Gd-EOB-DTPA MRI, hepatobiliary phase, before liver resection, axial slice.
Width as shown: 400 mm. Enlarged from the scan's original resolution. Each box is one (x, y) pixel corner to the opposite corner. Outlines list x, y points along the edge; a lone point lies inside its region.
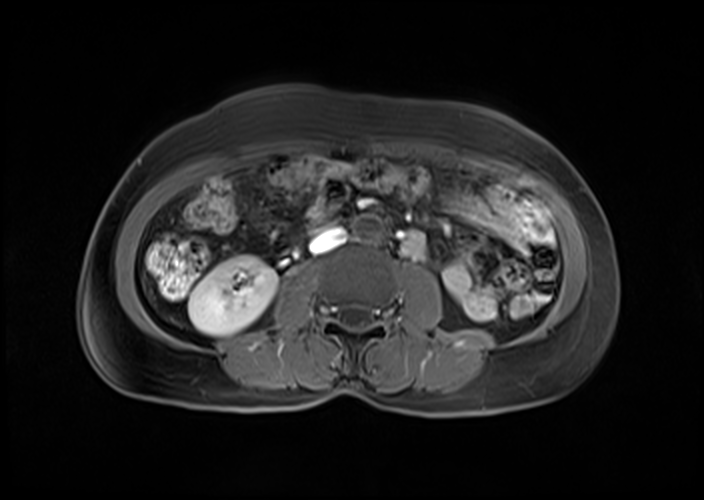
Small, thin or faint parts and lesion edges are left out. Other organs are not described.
{"right back muscle group (paraspinal)": "(222, 334) to (339, 387)", "left back muscle group (paraspinal)": "(364, 336) to (481, 391)"}